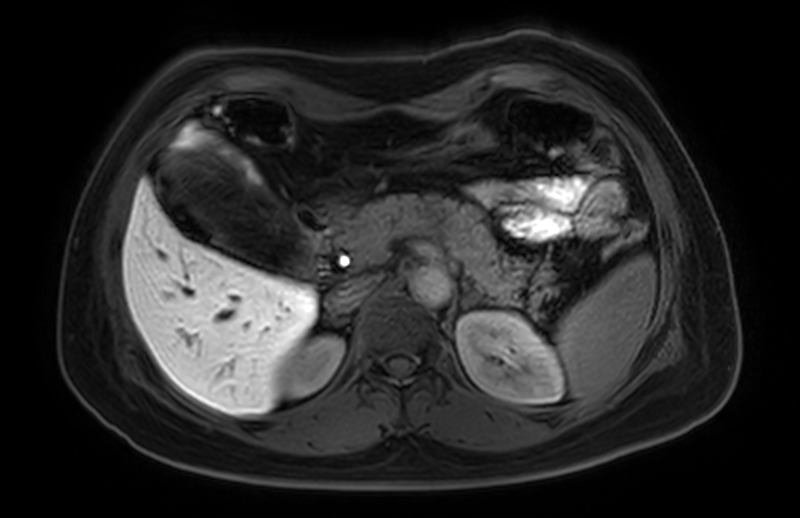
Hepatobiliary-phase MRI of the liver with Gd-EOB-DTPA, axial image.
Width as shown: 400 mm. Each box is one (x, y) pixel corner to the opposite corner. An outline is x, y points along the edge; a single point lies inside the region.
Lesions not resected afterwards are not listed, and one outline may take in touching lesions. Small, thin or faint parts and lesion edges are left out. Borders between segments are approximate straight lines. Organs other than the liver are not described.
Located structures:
- Segment V (right anterior section, inferior): outline 142,180 149,184 161,213 186,240 270,278 303,288 313,297 128,299 122,275 122,250 134,196
- Segment VI (right posterior section, inferior): outline 188,298 313,298 315,315 311,323 275,370 275,397 269,409 259,413 228,413 212,407 184,391 156,361 136,325 128,300
This slice passes through no resected lesion.